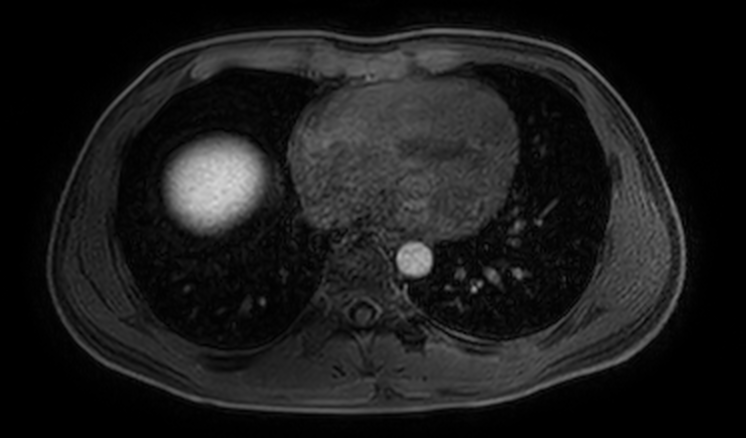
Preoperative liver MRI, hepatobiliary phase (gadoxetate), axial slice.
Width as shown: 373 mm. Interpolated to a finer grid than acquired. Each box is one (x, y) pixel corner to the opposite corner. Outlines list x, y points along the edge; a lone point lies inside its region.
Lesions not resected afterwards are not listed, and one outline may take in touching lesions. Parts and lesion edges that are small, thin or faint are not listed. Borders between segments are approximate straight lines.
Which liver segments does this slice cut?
Couinaud segments IV and VIII.
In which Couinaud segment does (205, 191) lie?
Couinaud segment VIII.
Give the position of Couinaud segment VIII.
Outline 194,140 203,140 244,168 267,178 261,205 229,231 198,233 180,229 162,207 164,162 180,146.